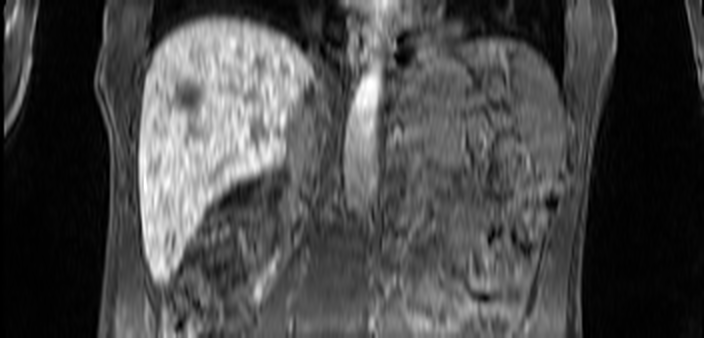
Liver MRI in the hepatobiliary phase after gadoxetic acid, coronal reconstruction from the axial series.
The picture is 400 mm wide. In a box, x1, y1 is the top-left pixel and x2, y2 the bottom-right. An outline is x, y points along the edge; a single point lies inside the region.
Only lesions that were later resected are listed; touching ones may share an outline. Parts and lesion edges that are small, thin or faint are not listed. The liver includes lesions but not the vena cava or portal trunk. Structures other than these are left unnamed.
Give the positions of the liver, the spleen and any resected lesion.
The liver is seen at outline 201,16 234,16 237,21 268,26 293,43 309,72 289,112 289,125 283,128 283,157 254,173 243,173 240,179 230,179 217,199 205,207 203,220 193,228 175,273 166,284 155,284 144,252 140,215 138,149 144,85 160,43 179,26. The spleen lies at outline 513,58 536,58 551,75 561,112 561,162 558,168 545,168 539,163 524,135 520,101 514,93. Focal liver lesion: outline 181,79 194,79 197,85 205,85 205,93 201,96 199,101 201,107 200,110 180,109 178,101 174,98 172,91 176,88 176,85 180,83, measuring 21 mm on this slice, hypointense to the surrounding liver.